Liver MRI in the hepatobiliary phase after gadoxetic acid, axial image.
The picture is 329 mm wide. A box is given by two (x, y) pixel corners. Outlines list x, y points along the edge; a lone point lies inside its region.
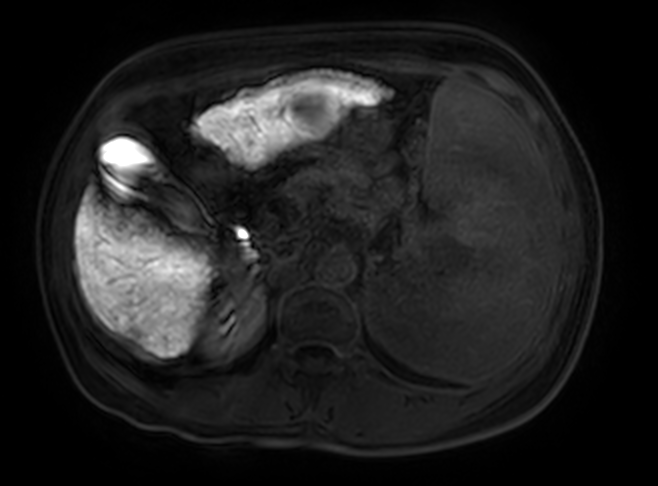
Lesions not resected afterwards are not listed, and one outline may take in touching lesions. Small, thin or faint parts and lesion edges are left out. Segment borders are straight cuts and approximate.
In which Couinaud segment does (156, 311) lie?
Segment VI.
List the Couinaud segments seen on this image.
Segments III, V and VI.
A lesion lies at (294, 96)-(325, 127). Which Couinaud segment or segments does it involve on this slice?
Segment III.
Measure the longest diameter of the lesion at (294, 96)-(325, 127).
About 16 mm.
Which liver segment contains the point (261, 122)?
Segment III.
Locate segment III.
Outline (312, 70) (371, 78) (391, 95) (377, 103) (352, 105) (323, 139) (296, 141) (259, 167) (228, 163) (194, 129) (206, 112) (231, 104) (242, 88) (261, 88).